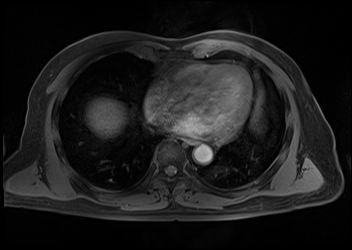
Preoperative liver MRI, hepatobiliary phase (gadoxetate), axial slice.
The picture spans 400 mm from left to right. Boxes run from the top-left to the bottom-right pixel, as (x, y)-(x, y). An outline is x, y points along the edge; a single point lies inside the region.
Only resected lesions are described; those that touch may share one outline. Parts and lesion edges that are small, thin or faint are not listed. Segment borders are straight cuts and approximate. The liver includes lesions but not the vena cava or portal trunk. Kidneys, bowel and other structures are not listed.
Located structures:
- Liver: (89, 100)-(124, 134)